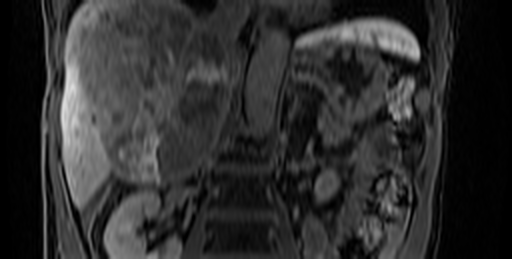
Hepatobiliary-phase MRI of the liver with Gd-EOB-DTPA, coronal reconstruction from the axial series.
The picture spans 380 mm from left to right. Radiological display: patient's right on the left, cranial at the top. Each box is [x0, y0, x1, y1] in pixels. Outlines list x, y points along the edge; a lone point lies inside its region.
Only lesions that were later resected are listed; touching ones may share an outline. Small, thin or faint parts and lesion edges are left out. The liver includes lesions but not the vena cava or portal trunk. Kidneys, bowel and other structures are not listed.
Findings:
- Liver: outline 84,0 181,0 203,17 209,35 218,36 221,47 229,53 233,74 229,116 225,128 217,130 213,152 201,159 199,172 191,173 188,181 154,189 152,185 127,185 111,173 85,205 78,205 70,193 66,154 62,152 66,146 60,98 68,75 70,21 and outline 361,16 388,16 390,20 404,24 407,31 419,41 419,59 409,60 407,56 397,56 389,48 379,48 377,44 355,44 352,39 327,39 324,44 308,44 306,48 296,47 296,37 301,36 303,32 313,32 315,28 331,28 333,24 341,24 343,20 359,20
- Spleen: outline 421,89 428,89 429,90 427,94 429,99 427,102 427,104 425,106 425,108 423,110 423,112 420,112 420,110 418,108 418,102 416,99
- Hepatic lesion: outline 138,0 175,0 196,12 193,19 209,29 203,35 216,36 231,57 213,152 196,173 163,189 131,185 112,168 100,140 108,110 94,104 82,75 80,41 96,31 98,13; measuring 142 mm on this slice; darker than the surrounding parenchyma